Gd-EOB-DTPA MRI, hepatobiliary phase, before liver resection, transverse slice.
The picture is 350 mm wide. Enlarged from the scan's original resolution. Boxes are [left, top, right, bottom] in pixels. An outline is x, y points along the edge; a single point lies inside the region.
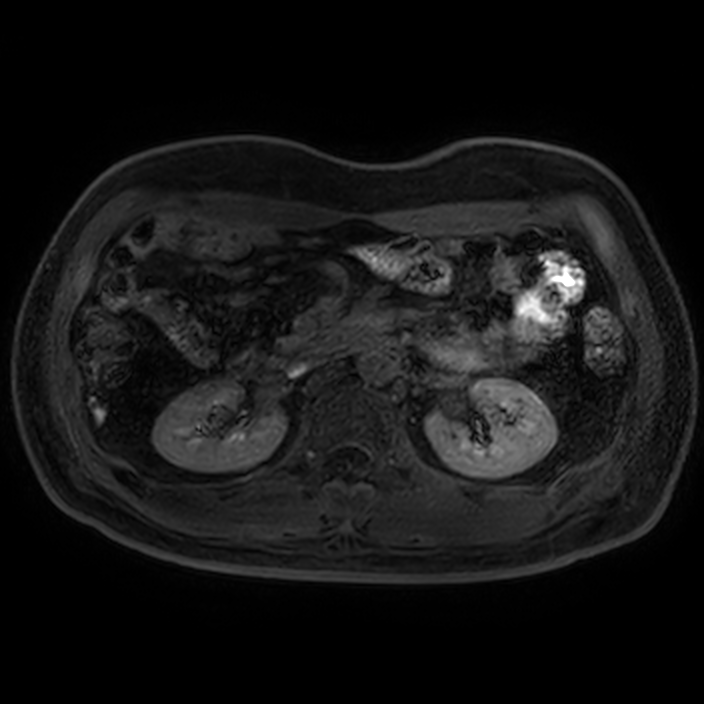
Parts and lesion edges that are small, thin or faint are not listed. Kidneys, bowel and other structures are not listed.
{"right paraspinal muscle group": "outline 276,476 289,476 301,484 308,502 337,482 343,490 341,519 326,521 320,515 319,533 250,537 172,523 150,501 162,492 215,492 225,500 265,486", "left paraspinal muscle group": "outline 428,482 461,492 480,508 496,496 529,496 545,508 547,515 521,537 481,541 394,541 364,531 356,523 356,494 373,490 389,500 400,490 417,490"}